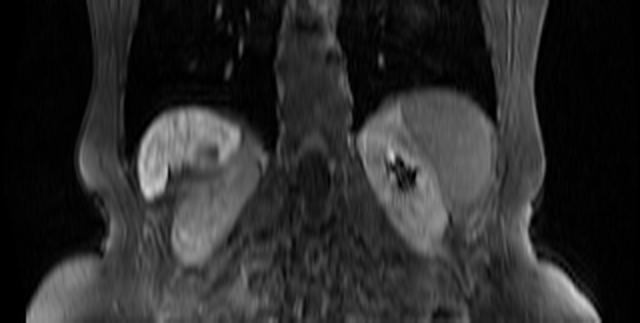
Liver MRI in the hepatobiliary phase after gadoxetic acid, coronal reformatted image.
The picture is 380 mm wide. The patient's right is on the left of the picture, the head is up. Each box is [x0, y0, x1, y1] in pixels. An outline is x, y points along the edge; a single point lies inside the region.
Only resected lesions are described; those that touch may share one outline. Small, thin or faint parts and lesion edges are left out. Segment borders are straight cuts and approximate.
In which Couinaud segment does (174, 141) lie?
S6.
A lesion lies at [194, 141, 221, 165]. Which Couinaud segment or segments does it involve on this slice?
S6.
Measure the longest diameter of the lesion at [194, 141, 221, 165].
About 18 mm.
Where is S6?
Outline 161,116 216,116 219,121 228,121 239,132 235,150 231,150 225,160 219,160 216,166 198,166 196,171 191,166 168,166 165,185 152,196 147,196 140,185 138,157 144,137.
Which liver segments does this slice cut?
S6.